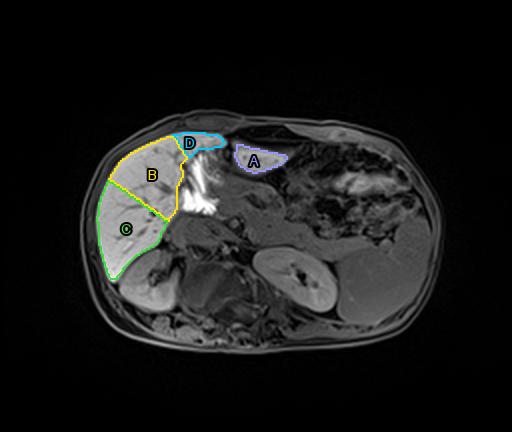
Liver MRI in the hepatobiliary phase after gadoxetic acid, axial image, with regions outlined and lettered.
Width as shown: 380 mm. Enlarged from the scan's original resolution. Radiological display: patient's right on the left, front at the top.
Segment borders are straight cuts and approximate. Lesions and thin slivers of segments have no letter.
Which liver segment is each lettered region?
A: S3
B: S5
C: S6
D: S4